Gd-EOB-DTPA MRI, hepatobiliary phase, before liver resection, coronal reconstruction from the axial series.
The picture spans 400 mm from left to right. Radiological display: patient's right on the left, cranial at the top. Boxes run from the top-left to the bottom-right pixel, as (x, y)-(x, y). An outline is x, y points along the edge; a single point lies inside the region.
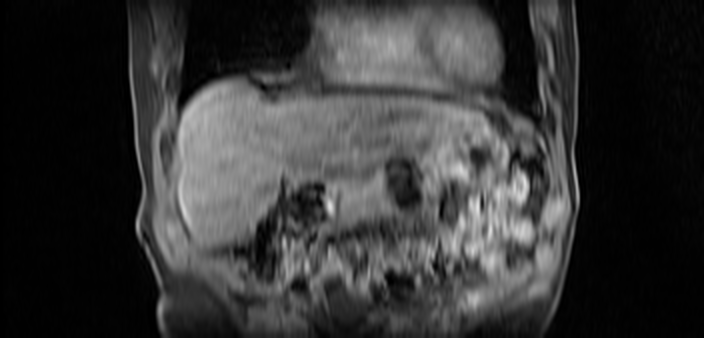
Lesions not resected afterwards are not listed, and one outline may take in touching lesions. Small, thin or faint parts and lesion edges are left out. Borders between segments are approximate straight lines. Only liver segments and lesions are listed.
Couinaud segment II is seen at (320, 95)-(475, 137). Couinaud segment III lies at outline (317, 137) (416, 137) (417, 141) (398, 142) (383, 157) (377, 157) (374, 163) (365, 163) (362, 168) (327, 168) (318, 179) (293, 179) (300, 159) (314, 146). Couinaud segment IV is seen at (178, 85)-(321, 247).